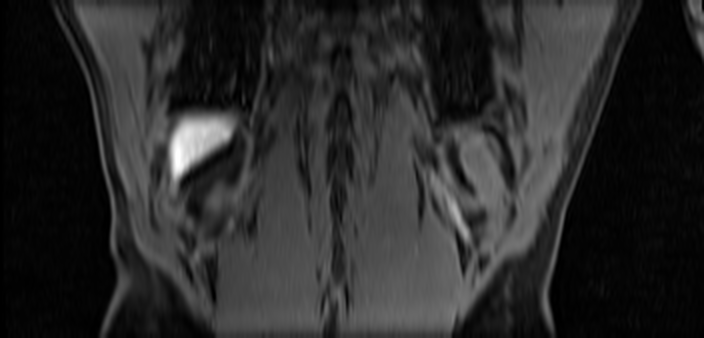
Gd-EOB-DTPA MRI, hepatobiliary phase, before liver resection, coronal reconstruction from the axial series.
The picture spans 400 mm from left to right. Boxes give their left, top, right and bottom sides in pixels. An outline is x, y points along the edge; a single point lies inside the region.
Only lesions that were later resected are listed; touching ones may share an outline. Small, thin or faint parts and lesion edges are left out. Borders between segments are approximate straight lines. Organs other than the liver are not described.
Segment VI (right posterior section, inferior): outline (175, 137) (228, 137) (229, 141) (226, 147) (217, 147) (214, 152) (209, 152) (207, 157) (201, 157) (198, 163) (193, 163) (177, 180) (173, 189) (170, 183) (172, 175) (168, 172) (168, 159). Segment VII (right posterior section, superior) occupies outline (191, 116) (230, 116) (233, 122) (230, 137) (180, 136) (176, 128) (184, 127).
No lesion that was later resected is cut by this slice.